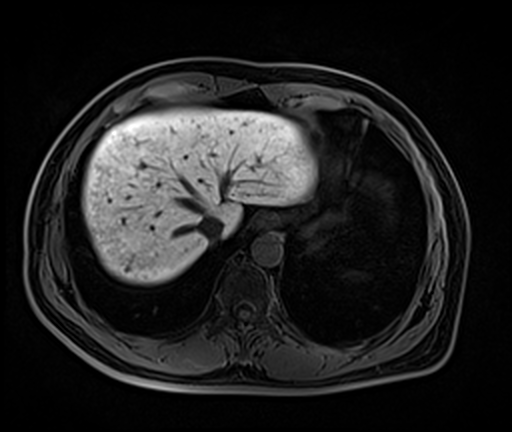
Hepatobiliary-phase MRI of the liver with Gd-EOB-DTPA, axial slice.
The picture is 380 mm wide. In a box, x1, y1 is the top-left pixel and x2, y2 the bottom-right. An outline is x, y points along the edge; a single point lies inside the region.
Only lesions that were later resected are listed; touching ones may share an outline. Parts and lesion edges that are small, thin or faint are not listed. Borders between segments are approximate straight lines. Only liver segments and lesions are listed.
Findings:
- Segment I (caudate lobe): outline 224,202 237,202 238,204 241,204 241,207 243,208 243,211 241,212 241,219 237,222 235,229 225,237 222,235 224,226 214,215 216,208
- Segment II (left lateral section, superior): outline 196,110 263,112 291,122 301,132 315,164 315,181 307,195 295,203 285,205 238,203 226,199 223,187 220,193
- Segment IV (left medial section): outline 178,110 195,110 221,194 221,203 213,213 199,205 195,207 201,215 196,213 94,153 104,136 116,126 138,116 165,114
- Segment VII (right posterior section, superior): outline 182,232 201,234 207,240 207,245 179,273 161,281 132,281 120,277 106,267 98,251 100,248
- Segment VIII (right anterior section, superior): outline 94,154 193,210 201,219 181,233 98,249 84,215 84,186 90,160